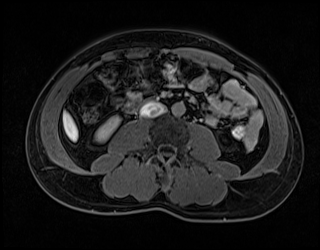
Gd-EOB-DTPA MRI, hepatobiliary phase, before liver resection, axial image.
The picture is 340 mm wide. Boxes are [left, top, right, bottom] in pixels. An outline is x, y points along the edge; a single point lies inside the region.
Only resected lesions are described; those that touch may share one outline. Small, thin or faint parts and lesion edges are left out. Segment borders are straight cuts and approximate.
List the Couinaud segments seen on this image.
Segment 6.